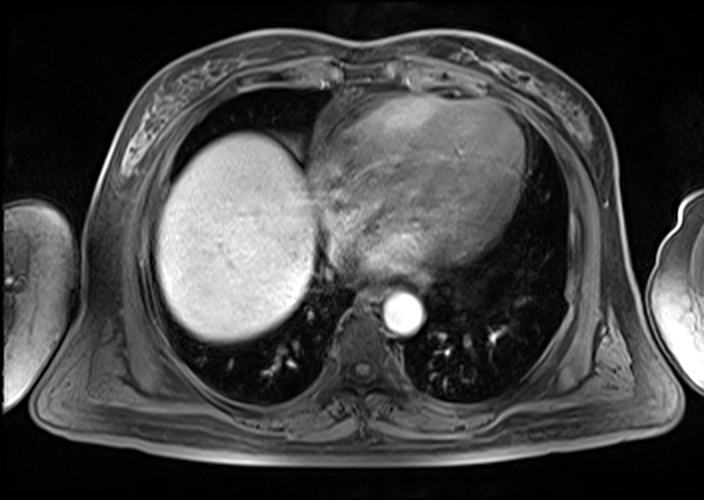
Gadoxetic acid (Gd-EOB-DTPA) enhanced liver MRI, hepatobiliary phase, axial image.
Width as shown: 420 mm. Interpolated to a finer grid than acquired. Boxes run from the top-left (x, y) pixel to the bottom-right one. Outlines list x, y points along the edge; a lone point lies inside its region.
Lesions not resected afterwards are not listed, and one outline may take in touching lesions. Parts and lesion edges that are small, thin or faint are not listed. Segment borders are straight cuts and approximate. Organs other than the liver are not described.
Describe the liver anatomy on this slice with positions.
Couinaud segment IV: (255, 169). Couinaud segment VII is seen at (222, 318). Couinaud segment VIII is seen at (213, 245).
This slice passes through no resected lesion.